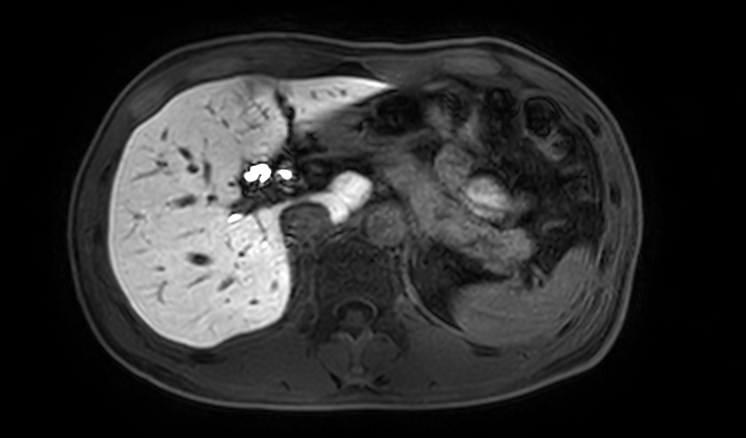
Preoperative liver MRI, hepatobiliary phase (gadoxetate), axial image.
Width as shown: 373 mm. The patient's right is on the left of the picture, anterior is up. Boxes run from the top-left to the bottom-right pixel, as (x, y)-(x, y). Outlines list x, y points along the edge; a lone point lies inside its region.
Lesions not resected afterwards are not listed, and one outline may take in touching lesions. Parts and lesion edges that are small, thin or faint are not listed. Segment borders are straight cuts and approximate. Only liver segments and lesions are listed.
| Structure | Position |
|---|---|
| segment I | outline (350, 172) (363, 174) (373, 189) (365, 203) (352, 209) (343, 221) (332, 223) (330, 210) (321, 201) (310, 198) (320, 192) (329, 194) (332, 182) (338, 176) |
| segment III | outline (330, 76) (361, 76) (395, 84) (397, 89) (384, 87) (345, 109) (292, 125) (294, 108) (276, 86) (288, 78) |
| segment IV | outline (238, 76) (261, 76) (273, 84) (285, 128) (283, 143) (273, 153) (259, 159) (242, 155) (239, 167) (209, 143) (158, 113) (160, 106) (190, 88) |
| segment V | outline (152, 112) (203, 140) (239, 168) (233, 179) (241, 188) (241, 199) (229, 206) (229, 215) (223, 220) (226, 224) (241, 222) (260, 206) (285, 206) (281, 210) (283, 251) (116, 275) (110, 249) (112, 178) (130, 134) |
| segment VI | outline (278, 252) (285, 252) (291, 262) (287, 309) (267, 329) (256, 329) (205, 347) (172, 341) (152, 331) (126, 301) (116, 277) |
No resected lesion lies on this slice.